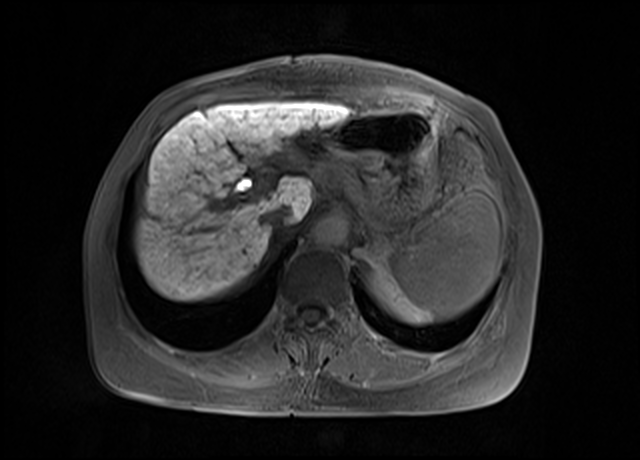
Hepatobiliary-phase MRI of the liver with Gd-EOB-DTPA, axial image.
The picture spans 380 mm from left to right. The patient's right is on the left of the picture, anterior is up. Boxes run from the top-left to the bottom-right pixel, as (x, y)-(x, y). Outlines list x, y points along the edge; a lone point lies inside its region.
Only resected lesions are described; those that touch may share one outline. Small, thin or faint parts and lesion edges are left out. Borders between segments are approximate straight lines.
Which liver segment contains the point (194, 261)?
Segment VI.
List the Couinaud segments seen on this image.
Segments I, III, IV, V and VI.
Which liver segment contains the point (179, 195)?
Segment V.